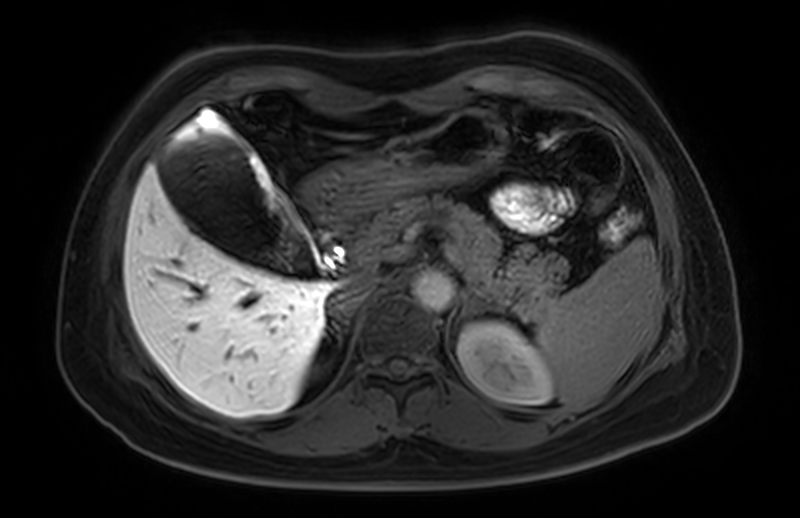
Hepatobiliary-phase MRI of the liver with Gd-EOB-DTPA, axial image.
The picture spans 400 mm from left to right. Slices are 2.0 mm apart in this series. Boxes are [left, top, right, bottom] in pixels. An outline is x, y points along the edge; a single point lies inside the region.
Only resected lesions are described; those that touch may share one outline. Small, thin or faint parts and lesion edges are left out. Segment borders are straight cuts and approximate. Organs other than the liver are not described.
Located structures:
- Couinaud segment V: outline 150,166 157,174 167,203 190,234 246,268 290,282 327,284 327,293 311,299 241,295 128,299 124,285 126,228 136,186
- Couinaud segment VI: [128, 296, 323, 417]
This slice passes through no resected lesion.